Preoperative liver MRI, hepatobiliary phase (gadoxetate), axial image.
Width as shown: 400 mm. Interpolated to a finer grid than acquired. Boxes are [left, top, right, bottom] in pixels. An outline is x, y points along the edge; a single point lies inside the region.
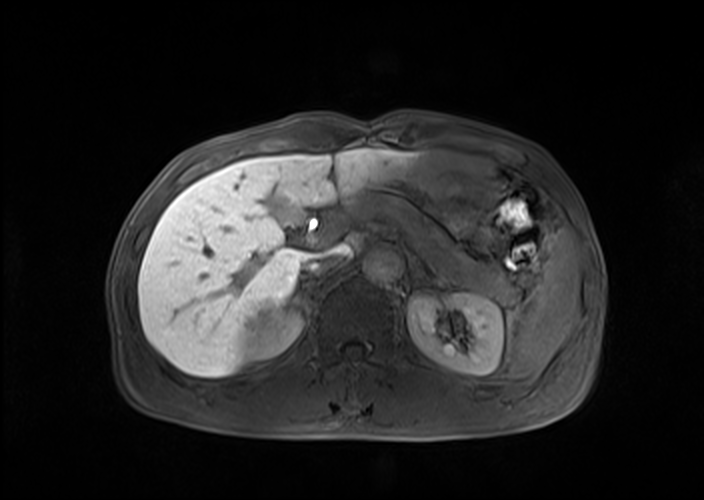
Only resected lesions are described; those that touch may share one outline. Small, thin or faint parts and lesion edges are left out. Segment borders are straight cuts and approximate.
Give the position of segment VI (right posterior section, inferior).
Outline 152,234 210,254 215,252 260,270 297,278 287,301 269,306 273,310 269,323 265,327 245,330 245,355 235,373 227,377 184,373 146,339 138,309 138,278.
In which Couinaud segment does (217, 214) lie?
Segment V (right anterior section, inferior).
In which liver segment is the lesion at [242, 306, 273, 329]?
Segment VI.
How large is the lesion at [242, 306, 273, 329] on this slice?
About 20 mm.
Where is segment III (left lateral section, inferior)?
Outline 348,148 396,152 427,150 429,153 422,155 403,179 393,183 368,183 349,201 340,201 334,181 334,156.
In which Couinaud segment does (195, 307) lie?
Segment VI (right posterior section, inferior).
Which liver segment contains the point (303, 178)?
Segment IV (left medial section).
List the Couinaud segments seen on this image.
Segments I, III, IV, V and VI.